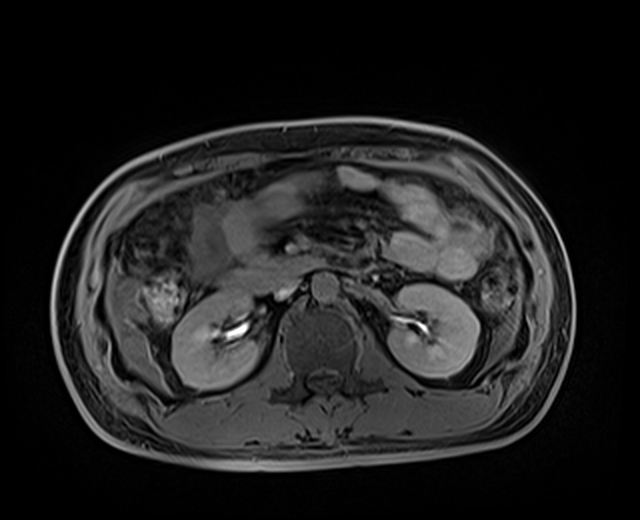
Hepatobiliary-phase MRI of the liver with Gd-EOB-DTPA, axial image.
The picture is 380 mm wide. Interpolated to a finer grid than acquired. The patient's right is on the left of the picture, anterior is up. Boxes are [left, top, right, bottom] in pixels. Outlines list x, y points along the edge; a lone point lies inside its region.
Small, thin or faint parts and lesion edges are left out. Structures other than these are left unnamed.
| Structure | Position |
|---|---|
| right paraspinal musculature | outline 234,400 263,400 264,406 285,406 290,414 313,406 323,427 315,435 309,429 296,433 297,443 196,447 162,425 180,408 |
| left paraspinal musculature | outline 396,392 412,396 485,394 495,408 495,417 479,429 429,439 392,439 385,435 358,435 350,439 349,429 336,427 336,412 346,404 351,404 354,410 361,410 368,405 370,398 |